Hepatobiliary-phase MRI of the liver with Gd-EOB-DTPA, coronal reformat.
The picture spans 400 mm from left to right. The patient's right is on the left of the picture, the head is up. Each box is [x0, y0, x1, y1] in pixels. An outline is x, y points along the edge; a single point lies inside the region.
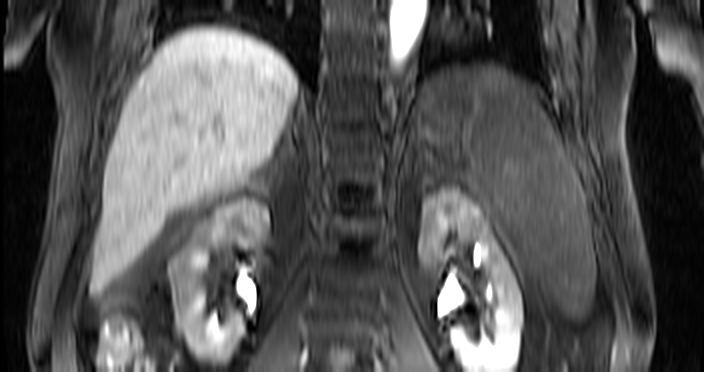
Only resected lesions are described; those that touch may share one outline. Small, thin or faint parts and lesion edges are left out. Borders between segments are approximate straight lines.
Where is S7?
Outline 209,23 216,23 219,29 260,35 265,47 275,47 287,59 299,77 293,108 124,109 136,82 146,79 146,71 154,68 152,59 164,50 166,42 185,29 206,29.
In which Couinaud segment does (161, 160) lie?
S6.
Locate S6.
Outline 123,110 288,110 289,114 271,155 260,168 248,179 231,179 218,191 205,191 198,202 167,214 161,222 165,231 151,248 91,301 88,286 96,228 104,207 104,170.
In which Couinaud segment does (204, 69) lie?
S7.
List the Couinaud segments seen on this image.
S6 and S7.